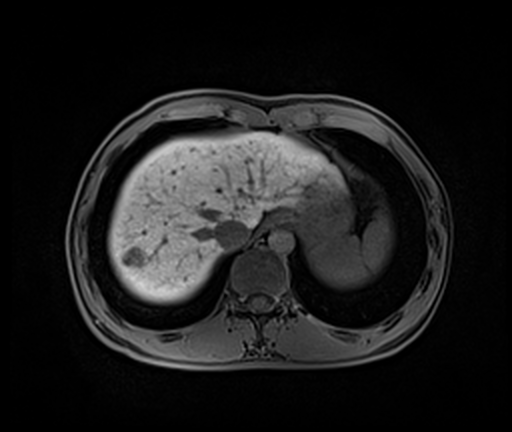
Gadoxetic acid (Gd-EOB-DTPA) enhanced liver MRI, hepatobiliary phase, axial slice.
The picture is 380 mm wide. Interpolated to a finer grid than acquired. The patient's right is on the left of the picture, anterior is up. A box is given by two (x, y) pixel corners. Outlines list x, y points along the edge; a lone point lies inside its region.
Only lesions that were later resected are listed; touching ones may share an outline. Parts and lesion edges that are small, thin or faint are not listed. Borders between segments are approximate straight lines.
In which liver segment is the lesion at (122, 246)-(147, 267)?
Segment VII.
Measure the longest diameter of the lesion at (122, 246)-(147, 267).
About 21 mm.
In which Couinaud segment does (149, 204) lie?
Segment VIII (right anterior section, superior).
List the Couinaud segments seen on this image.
Segments I, II, IV, VII and VIII.
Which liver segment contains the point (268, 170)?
Segment II (left lateral section, superior).
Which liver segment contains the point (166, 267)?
Segment VII (right posterior section, superior).
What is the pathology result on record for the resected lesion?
Hepatocellular carcinoma.